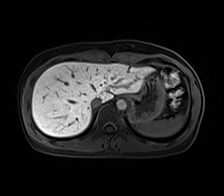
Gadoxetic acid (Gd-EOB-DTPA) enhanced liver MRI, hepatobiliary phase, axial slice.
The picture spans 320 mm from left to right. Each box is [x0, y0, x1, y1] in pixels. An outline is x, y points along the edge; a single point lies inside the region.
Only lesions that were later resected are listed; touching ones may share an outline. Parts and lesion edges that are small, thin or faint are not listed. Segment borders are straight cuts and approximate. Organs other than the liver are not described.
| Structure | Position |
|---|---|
| segment I | (105, 96) |
| segment II | (122, 78) |
| segment IV | (97, 75) |
| segment VII | (59, 118) |
| segment VIII | (63, 81) |